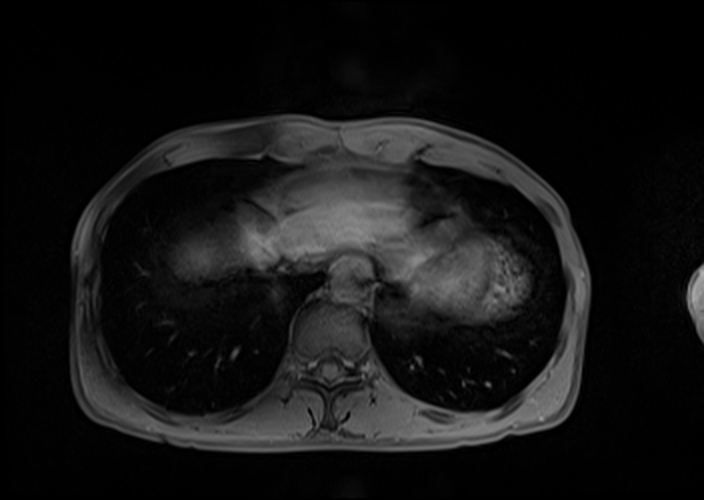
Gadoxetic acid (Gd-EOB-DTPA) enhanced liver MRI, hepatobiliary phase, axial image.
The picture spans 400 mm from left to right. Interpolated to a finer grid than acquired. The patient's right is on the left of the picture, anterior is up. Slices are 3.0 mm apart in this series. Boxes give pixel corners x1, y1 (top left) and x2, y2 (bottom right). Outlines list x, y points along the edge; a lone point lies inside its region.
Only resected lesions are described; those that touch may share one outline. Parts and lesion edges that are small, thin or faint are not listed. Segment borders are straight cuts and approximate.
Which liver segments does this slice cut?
Segments 2 and 4.
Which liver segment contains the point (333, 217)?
Segment 2.